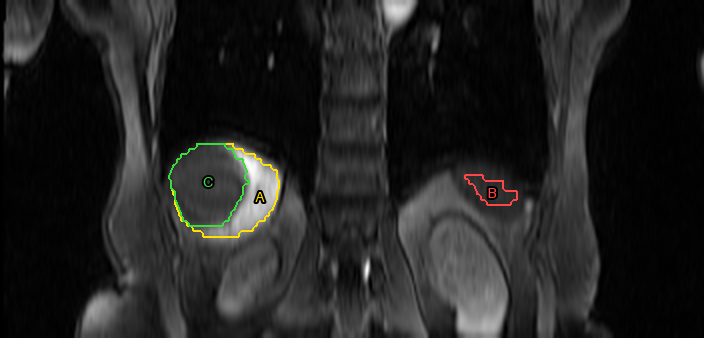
Gadoxetic acid (Gd-EOB-DTPA) enhanced liver MRI, hepatobiliary phase, coronal reformatted image, with regions outlined and lettered.
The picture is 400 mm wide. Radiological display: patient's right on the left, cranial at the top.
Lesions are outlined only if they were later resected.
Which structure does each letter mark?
A: liver
B: spleen
C: focal liver lesion (later resected)